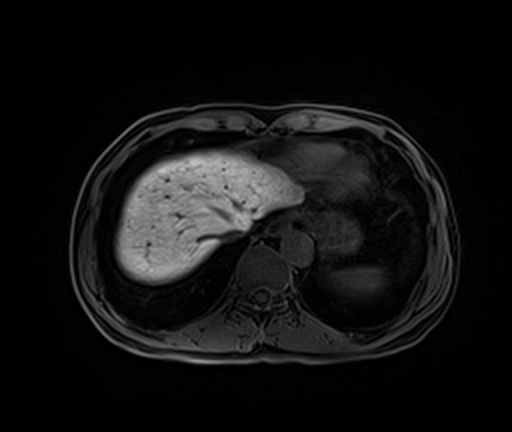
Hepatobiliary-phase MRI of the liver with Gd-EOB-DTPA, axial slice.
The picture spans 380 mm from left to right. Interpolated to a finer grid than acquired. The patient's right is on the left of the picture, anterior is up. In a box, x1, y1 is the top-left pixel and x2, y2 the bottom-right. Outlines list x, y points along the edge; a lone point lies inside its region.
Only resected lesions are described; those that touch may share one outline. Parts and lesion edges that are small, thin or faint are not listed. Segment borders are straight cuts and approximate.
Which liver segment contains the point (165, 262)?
S7.
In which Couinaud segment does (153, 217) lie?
S8.
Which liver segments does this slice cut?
S2, S4, S7 and S8.